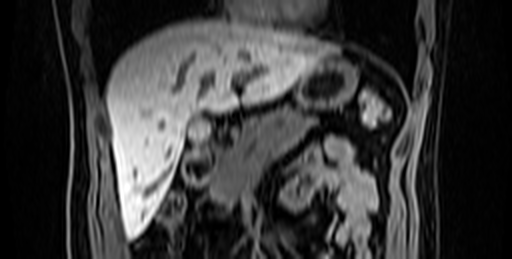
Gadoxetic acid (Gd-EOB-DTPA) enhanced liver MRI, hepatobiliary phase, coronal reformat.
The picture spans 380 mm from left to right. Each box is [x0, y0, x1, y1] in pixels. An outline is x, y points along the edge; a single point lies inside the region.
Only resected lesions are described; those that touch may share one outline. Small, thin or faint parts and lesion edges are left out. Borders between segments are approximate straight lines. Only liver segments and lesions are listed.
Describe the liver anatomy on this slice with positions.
Segment II occupies [238, 24, 335, 76]. Segment III is seen at [242, 77, 297, 104]. Segment IV: outline 209,20 220,20 222,24 236,24 237,35 241,41 239,55 243,75 233,76 229,86 237,98 237,104 233,108 227,108 225,112 210,112 204,104 208,95 206,29. Segment V is seen at [108, 101, 205, 238]. Segment VIII occupies [108, 20, 207, 100].